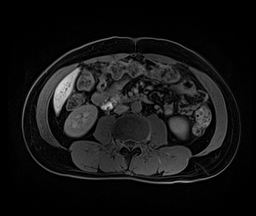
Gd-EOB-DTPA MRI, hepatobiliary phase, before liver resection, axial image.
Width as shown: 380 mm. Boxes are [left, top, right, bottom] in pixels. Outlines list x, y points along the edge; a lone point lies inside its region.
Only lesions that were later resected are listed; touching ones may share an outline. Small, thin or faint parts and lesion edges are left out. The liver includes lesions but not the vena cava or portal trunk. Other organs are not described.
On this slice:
- Liver: outline 76,69 77,69 78,71 74,78 71,89 63,101 59,110 57,112 54,107 54,95 56,88 65,77
- Right paraspinal muscle group: [71, 149, 126, 171]
- Left paraspinal muscle group: [130, 150, 187, 174]
This slice passes through no resected lesion.